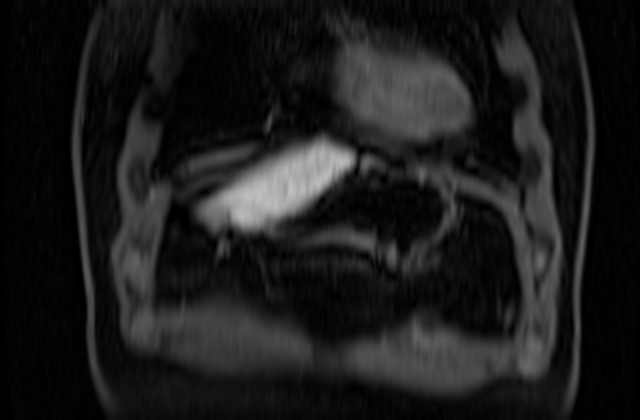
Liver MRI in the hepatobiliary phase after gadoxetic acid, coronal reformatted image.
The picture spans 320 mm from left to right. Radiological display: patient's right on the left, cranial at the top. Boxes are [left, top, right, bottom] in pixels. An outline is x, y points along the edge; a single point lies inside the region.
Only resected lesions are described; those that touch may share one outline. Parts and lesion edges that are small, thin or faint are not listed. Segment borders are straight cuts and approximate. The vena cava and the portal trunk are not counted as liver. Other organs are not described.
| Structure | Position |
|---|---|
| liver | outline 315,140 346,147 353,159 345,173 337,174 310,202 289,209 286,216 269,216 260,230 245,230 234,222 230,209 222,216 204,215 204,204 223,189 232,189 267,161 288,154 291,147 312,147 |
No resected lesion lies on this slice.